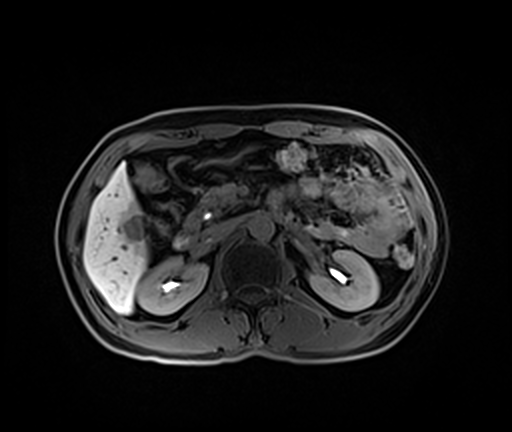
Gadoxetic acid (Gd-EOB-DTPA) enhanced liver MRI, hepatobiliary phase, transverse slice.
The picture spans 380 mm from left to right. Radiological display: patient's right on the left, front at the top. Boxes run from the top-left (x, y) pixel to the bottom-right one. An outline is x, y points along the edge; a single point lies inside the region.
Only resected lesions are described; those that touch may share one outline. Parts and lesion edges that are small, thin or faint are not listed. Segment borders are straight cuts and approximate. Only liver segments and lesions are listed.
{"Couinaud segment V": "(115, 221)", "Couinaud segment VI": "(115, 272)", "liver lesion": "(124, 216) to (143, 241); lying in Couinaud segment V; 20 mm across on this slice; darker than the surrounding parenchyma"}